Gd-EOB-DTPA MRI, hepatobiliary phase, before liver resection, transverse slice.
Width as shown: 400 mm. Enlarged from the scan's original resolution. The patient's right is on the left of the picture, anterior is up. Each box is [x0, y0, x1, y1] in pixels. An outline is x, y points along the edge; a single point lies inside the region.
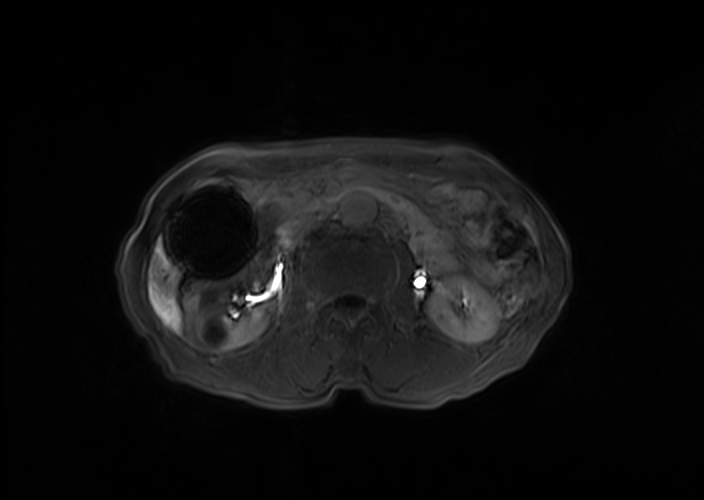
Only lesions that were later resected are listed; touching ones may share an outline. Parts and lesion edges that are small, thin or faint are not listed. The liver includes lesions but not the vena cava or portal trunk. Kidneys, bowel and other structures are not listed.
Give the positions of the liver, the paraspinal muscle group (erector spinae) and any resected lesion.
The liver is seen at [148, 236, 183, 333]. Right paraspinal muscle group (erector spinae): (291, 363). The left paraspinal muscle group (erector spinae) is seen at [362, 334, 479, 391].